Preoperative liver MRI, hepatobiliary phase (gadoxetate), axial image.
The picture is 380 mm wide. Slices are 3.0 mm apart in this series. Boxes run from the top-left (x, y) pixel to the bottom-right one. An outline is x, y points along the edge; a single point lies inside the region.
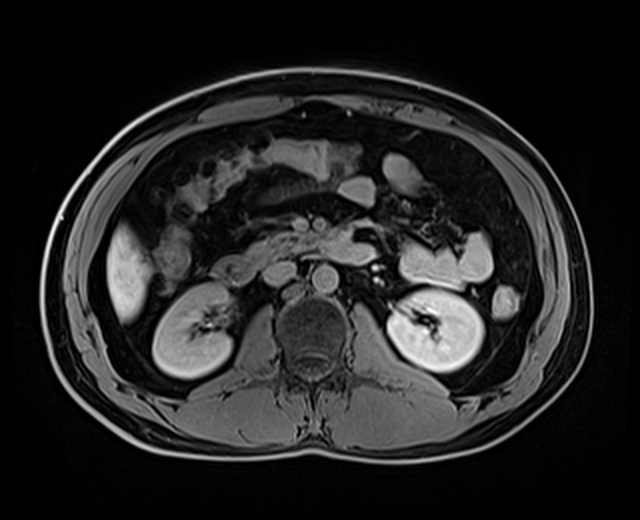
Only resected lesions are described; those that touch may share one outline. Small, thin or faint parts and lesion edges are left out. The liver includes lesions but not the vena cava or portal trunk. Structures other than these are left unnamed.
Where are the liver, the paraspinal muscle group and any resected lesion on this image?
The liver is seen at (108, 230) to (143, 317). The right paraspinal muscle group lies at (170, 388) to (307, 443). The left paraspinal muscle group lies at (318, 384) to (459, 447).